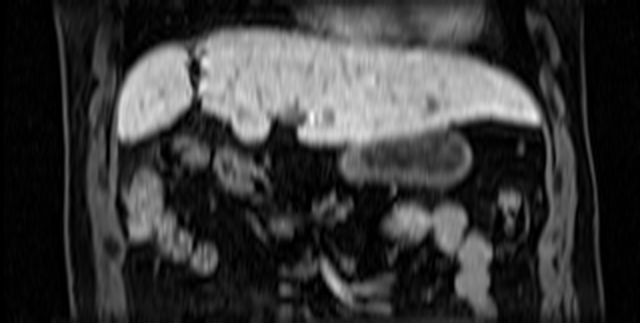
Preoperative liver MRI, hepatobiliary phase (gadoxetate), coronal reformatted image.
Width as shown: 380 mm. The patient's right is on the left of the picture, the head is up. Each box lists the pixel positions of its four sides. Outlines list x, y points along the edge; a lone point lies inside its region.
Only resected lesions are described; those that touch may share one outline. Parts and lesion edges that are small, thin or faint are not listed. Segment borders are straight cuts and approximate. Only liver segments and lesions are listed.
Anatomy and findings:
- Segment 2: outline (329, 40) (348, 40) (350, 45) (380, 45) (382, 50) (454, 50) (457, 56) (483, 61) (493, 71) (505, 71) (513, 81) (518, 81) (537, 115) (304, 115) (304, 107) (326, 74)
- Segment 3: outline (304, 116) (467, 116) (467, 119) (447, 120) (434, 130) (403, 135) (400, 140) (371, 140) (369, 145) (344, 145) (342, 140) (329, 140) (327, 145) (306, 145) (298, 134)
- Segment 4: outline (215, 30) (288, 30) (291, 35) (306, 35) (308, 40) (327, 41) (325, 74) (311, 99) (303, 110) (281, 110) (278, 115) (271, 115) (269, 129) (262, 140) (243, 140) (236, 134) (230, 120) (204, 109) (200, 95) (200, 46)
- Segment 5: outline (118, 126) (156, 126) (157, 129) (149, 130) (146, 135) (139, 135) (136, 140) (125, 140) (120, 134)
- Segment 8: outline (159, 45) (199, 46) (199, 95) (195, 95) (187, 109) (181, 110) (166, 125) (118, 125) (118, 102) (126, 77) (142, 56) (146, 56) (149, 50) (157, 50)
No resected lesion lies on this slice.